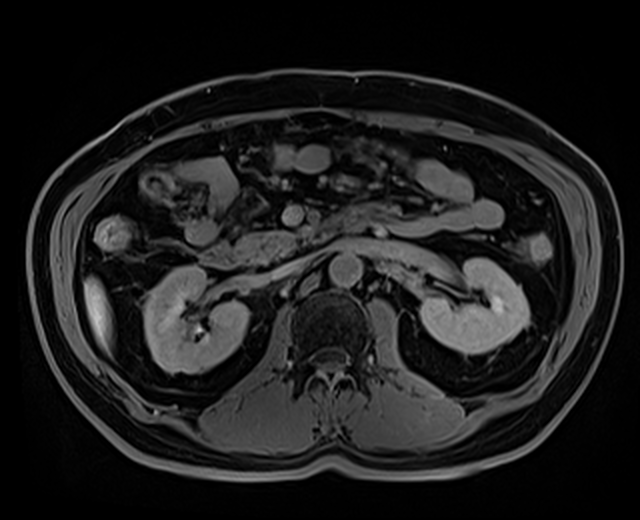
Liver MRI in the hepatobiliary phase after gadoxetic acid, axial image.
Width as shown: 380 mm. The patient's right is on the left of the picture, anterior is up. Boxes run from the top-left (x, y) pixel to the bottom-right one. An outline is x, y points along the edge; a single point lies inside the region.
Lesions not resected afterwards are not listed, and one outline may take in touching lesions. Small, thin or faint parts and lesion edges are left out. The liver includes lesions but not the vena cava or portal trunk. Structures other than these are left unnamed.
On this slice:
- Liver: (84, 280) to (109, 341)
- Right back muscle group (paraspinal): (200, 382) to (325, 449)
- Left back muscle group (paraspinal): (334, 382) to (465, 449)
No lesion that was later resected is cut by this slice.